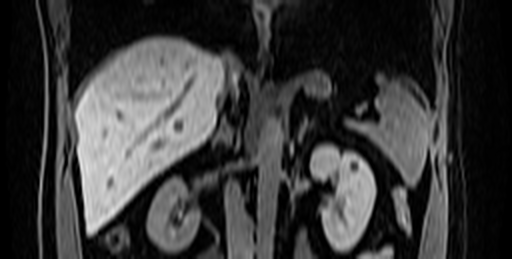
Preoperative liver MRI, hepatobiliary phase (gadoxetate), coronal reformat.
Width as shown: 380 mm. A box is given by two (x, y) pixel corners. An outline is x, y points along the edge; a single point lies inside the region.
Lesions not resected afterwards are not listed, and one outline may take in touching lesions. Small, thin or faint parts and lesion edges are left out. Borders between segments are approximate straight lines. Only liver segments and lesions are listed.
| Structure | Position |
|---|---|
| segment 6 | outline (77, 113) (215, 113) (215, 124) (200, 145) (182, 153) (176, 161) (155, 173) (129, 201) (123, 203) (121, 209) (115, 211) (112, 218) (89, 234) (78, 156) |
| segment 7 | outline (151, 36) (174, 36) (176, 40) (186, 40) (195, 49) (201, 49) (203, 53) (209, 53) (219, 61) (223, 83) (215, 112) (78, 112) (78, 106) (90, 82) (100, 69) (122, 49) (128, 49) (137, 40) (149, 40) |
No resected lesion lies on this slice.